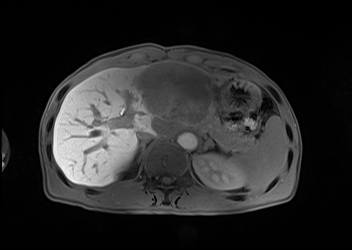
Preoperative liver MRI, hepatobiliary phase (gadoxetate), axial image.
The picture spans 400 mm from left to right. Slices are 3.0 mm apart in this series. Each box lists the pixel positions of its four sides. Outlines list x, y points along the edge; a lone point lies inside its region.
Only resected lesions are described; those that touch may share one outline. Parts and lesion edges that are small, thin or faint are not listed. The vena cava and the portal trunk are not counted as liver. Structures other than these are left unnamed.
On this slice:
- Liver: outline (168, 59) (190, 62) (208, 75) (216, 109) (215, 114) (198, 127) (192, 130) (181, 130) (171, 136) (162, 137) (139, 130) (137, 149) (115, 180) (104, 185) (82, 185) (72, 182) (62, 172) (53, 154) (55, 121) (65, 96) (86, 78) (104, 69) (112, 67) (133, 68)
- Spleen: outline (274, 116) (277, 116) (281, 121) (281, 160) (268, 180) (263, 184) (252, 184) (248, 174) (246, 173) (245, 166) (242, 163) (242, 157) (247, 156) (260, 144) (262, 137) (266, 132) (267, 121)
- Liver lesion: outline (161, 61) (190, 65) (206, 73) (211, 83) (209, 94) (212, 104) (208, 112) (208, 118) (204, 123) (192, 130) (181, 130) (166, 137) (162, 137) (152, 130) (150, 122) (154, 114) (145, 109) (138, 88) (141, 73) (148, 66); longest diameter 92 mm here; darker than the surrounding parenchyma